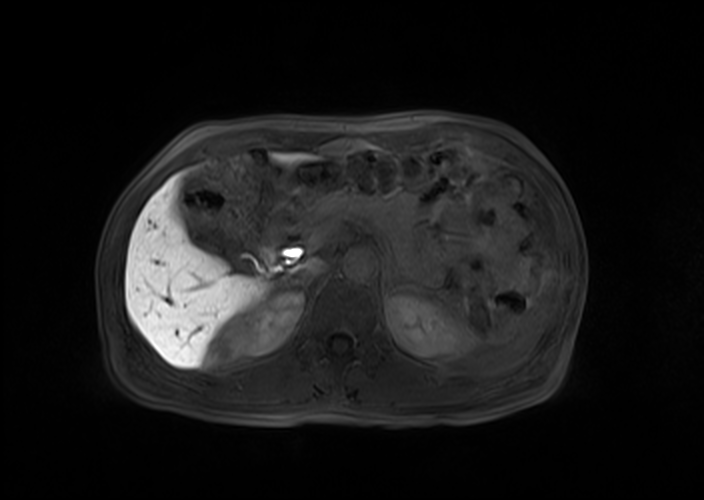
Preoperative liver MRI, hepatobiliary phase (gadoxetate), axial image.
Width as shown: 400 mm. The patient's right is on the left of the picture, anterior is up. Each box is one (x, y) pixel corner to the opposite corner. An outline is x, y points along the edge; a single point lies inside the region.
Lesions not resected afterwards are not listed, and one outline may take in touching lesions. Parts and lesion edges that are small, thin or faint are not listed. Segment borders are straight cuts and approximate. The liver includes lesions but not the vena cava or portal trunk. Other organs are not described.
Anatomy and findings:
- Liver: outline 170,178 177,178 171,209 189,243 221,260 230,274 259,282 257,299 241,313 228,317 215,334 216,338 225,336 233,342 233,355 220,361 212,355 208,345 199,367 178,367 160,355 134,323 126,307 126,264 134,228 144,206 and box (270, 152) to (315, 161)
- Spleen: outline 548,280 555,282 557,291 551,302 547,323 529,351 520,353 519,359 503,371 474,371 472,356 487,352 488,348 494,346 509,344 510,340 516,337 520,328 528,321 534,302
- Right paraspinal muscle group (erector spinae): (285, 382)
- Left paraspinal muscle group (erector spinae): (393, 383)
- Focal liver lesion: (210, 336) to (235, 361); 15 mm across on this slice; darker than the surrounding parenchyma